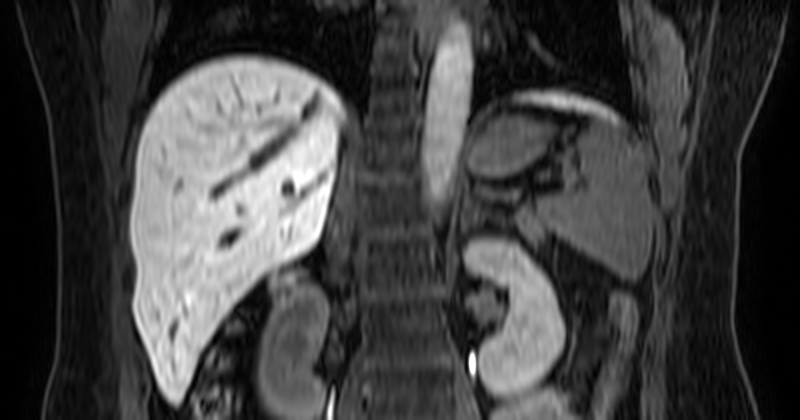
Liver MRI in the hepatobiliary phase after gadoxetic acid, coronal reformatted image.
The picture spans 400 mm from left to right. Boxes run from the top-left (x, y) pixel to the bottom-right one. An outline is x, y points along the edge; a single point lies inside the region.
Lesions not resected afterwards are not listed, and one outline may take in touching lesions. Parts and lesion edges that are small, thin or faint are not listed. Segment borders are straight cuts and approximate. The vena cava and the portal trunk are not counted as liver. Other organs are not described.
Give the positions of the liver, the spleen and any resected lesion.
The liver lies at outline 231,56 262,56 265,60 290,64 314,76 333,93 341,113 331,169 333,182 315,242 306,251 263,271 223,313 195,361 181,398 169,399 158,382 134,310 138,265 130,217 138,149 144,125 160,97 193,68 and outline 537,88 552,88 555,92 570,92 573,96 582,96 585,100 592,100 595,104 606,104 615,113 621,126 615,127 608,115 599,115 596,111 567,111 564,107 549,107 546,103 533,103 530,99 524,98 525,92 534,92. The spleen is seen at outline 593,112 617,113 619,126 627,129 623,138 645,165 651,242 647,266 634,283 559,235 538,210 546,206 539,200 580,186 582,129.